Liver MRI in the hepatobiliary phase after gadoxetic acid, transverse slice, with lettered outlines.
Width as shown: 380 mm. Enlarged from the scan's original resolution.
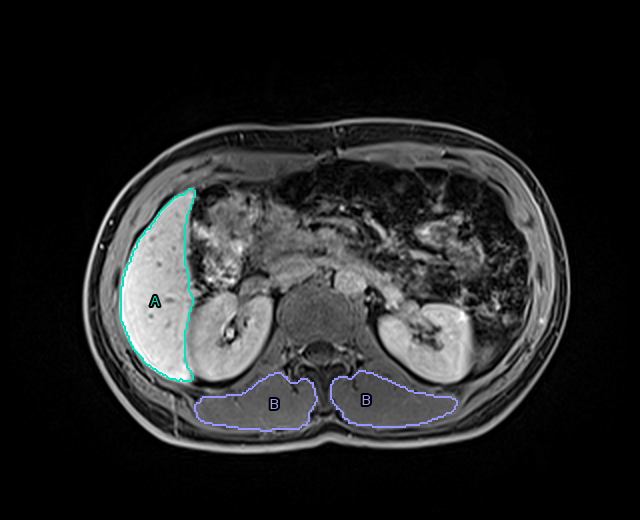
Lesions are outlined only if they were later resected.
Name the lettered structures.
A: liver
B: back muscle group (paraspinal)